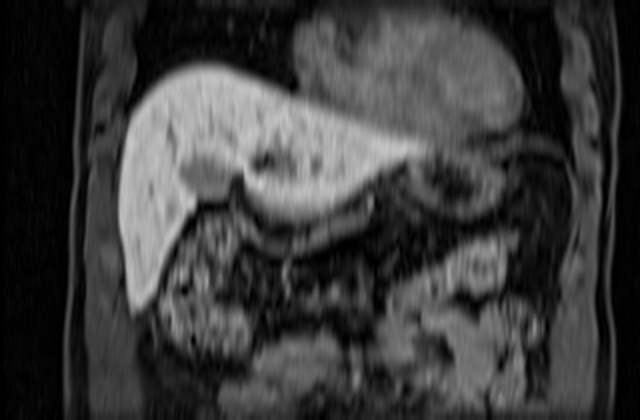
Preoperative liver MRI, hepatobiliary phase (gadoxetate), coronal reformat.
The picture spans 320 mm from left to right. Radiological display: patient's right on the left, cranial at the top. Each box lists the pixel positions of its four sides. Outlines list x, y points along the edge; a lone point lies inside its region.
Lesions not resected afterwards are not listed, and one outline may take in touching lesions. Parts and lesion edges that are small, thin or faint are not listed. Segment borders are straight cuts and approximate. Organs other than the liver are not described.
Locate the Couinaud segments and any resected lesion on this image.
Segment II (left lateral section, superior): outline (311, 105) (320, 105) (323, 112) (336, 112) (339, 119) (374, 119) (377, 126) (390, 126) (393, 133) (422, 133) (427, 152) (288, 153) (294, 141) (308, 131). Segment III (left lateral section, inferior) lies at left=250, top=154, right=419, bottom=209. Segment IV (left medial section) is seen at outline (205, 63) (209, 70) (236, 70) (257, 91) (280, 91) (309, 106) (307, 131) (287, 148) (287, 159) (255, 160) (255, 168) (269, 173) (255, 174) (248, 188) (240, 167) (193, 160) (166, 124) (166, 92) (181, 70) (202, 70). Segment V (right anterior section, inferior) is seen at left=118, top=147, right=197, bottom=320. Segment VIII (right anterior section, superior) is seen at outline (175, 70) (177, 82) (165, 92) (165, 124) (173, 127) (183, 146) (123, 146) (130, 113) (136, 110) (141, 98) (146, 98) (157, 84) (164, 84).
No lesion that was later resected is cut by this slice.